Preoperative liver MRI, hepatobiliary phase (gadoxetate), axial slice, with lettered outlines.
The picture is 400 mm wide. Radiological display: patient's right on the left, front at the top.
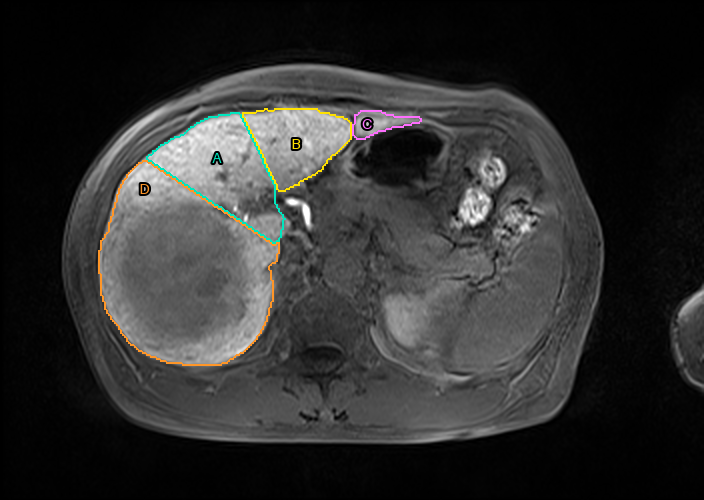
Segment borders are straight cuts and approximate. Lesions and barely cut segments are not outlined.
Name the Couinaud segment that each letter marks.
A: segment V
B: segment IV
C: segment III
D: segment VI